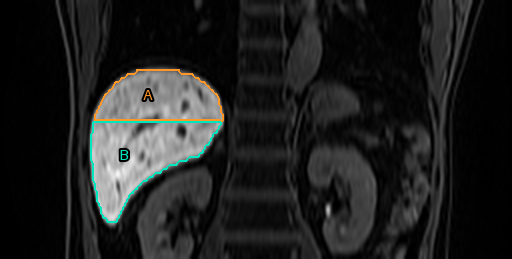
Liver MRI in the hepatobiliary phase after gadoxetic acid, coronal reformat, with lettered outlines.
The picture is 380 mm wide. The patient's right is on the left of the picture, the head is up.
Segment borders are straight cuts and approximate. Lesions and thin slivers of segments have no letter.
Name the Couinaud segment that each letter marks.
A: segment VII
B: segment VI